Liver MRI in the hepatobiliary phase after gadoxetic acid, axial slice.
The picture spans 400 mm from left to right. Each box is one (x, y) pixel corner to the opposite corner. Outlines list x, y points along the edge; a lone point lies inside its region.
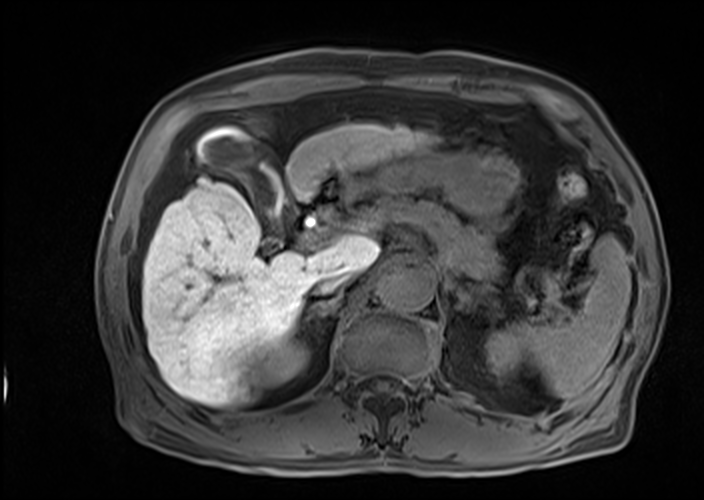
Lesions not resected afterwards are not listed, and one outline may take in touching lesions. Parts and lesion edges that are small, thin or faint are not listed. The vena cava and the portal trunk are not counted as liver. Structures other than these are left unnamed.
Liver: outline 200,180 225,184 243,198 259,226 255,255 266,264 284,252 307,262 352,234 379,244 379,255 365,269 314,279 309,284 291,327 277,343 260,349 247,362 243,372 247,397 223,405 182,395 164,379 150,353 144,323 144,264 150,244 166,208 185,198 and outline 352,124 405,128 423,136 425,141 361,167 338,167 321,180 311,201 300,203 286,177 286,166 294,150 314,136. The spleen lies at outline 604,238 615,240 621,248 619,263 625,280 621,319 595,377 571,395 558,395 532,363 526,332 534,326 571,322 580,313 582,300 596,281 596,246.
No resected lesion lies on this slice.